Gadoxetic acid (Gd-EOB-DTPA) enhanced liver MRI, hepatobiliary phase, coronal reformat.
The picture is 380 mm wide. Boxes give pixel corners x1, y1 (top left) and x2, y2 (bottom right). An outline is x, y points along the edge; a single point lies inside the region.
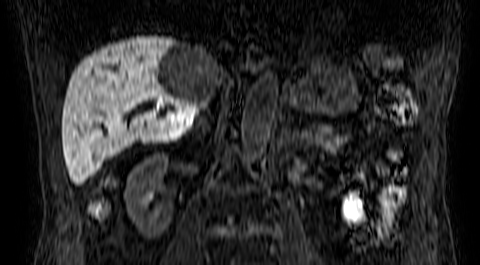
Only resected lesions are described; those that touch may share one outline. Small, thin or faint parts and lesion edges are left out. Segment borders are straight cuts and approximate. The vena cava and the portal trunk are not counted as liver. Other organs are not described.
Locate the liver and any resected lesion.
The liver occupies x1=62 y1=35 x2=224 y2=183. Hepatic lesion: x1=158 y1=43 x2=223 y2=102, in segment VII, longest diameter 53 mm here, hypointense relative to the liver.